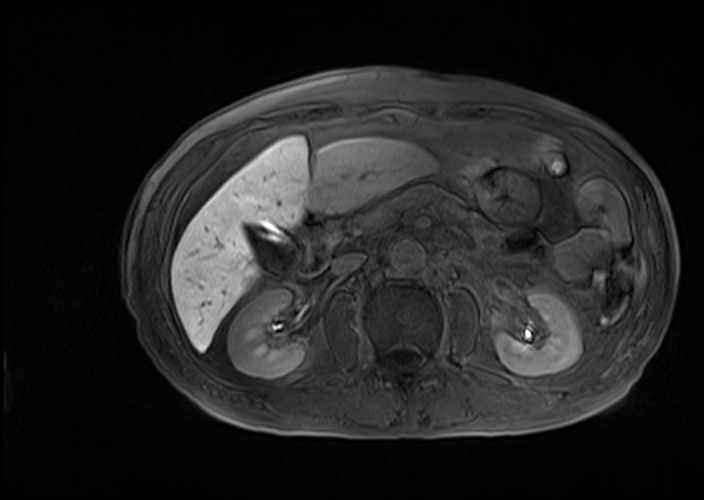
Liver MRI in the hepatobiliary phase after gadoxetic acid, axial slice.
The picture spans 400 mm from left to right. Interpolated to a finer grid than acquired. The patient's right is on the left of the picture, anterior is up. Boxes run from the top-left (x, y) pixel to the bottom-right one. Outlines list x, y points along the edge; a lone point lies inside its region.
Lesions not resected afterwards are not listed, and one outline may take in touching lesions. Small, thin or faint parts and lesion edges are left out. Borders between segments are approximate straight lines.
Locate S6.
(170, 268) to (257, 351).
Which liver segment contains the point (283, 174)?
S4.
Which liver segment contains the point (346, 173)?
S3.
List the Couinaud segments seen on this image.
S3, S4, S5 and S6.
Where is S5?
Outline 238,172 251,182 287,226 280,227 275,223 248,223 245,226 251,261 257,269 170,267 172,254 198,210.